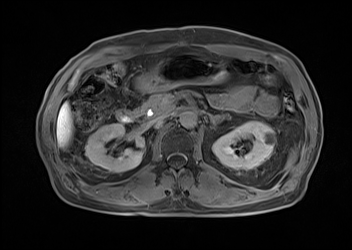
Gd-EOB-DTPA MRI, hepatobiliary phase, before liver resection, axial image.
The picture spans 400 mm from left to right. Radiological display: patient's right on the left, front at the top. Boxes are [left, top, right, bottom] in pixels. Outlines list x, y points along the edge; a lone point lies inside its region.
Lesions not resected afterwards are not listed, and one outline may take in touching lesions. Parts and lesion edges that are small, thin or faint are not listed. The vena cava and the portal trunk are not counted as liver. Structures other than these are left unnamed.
The liver lies at outline 67,101 68,102 67,104 69,107 69,115 71,120 70,122 71,124 71,135 70,136 69,142 66,145 62,147 58,147 57,144 57,118 58,117 58,114 61,109 61,106 62,106 63,104. Right paraspinal musculature: outline 148,175 154,176 157,186 160,185 159,179 162,176 172,178 173,189 166,190 162,200 145,204 138,203 130,195 127,197 133,203 129,204 107,201 99,195 101,191 126,188. Left paraspinal musculature: outline 203,174 220,180 227,189 242,190 246,197 239,203 225,206 215,202 203,204 191,200 189,192 184,191 181,186 181,180 191,177 196,187 199,182 197,178.
No resected lesion lies on this slice.